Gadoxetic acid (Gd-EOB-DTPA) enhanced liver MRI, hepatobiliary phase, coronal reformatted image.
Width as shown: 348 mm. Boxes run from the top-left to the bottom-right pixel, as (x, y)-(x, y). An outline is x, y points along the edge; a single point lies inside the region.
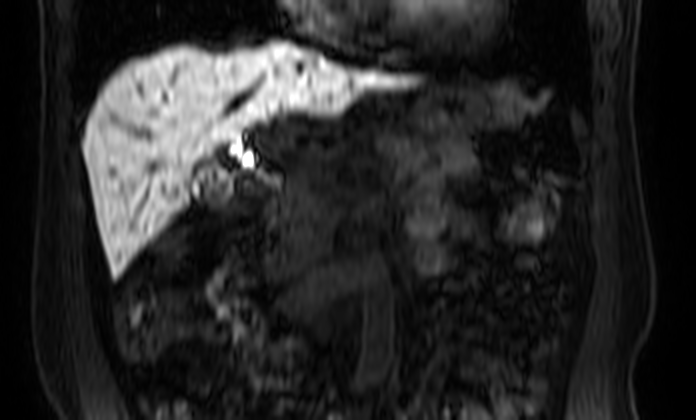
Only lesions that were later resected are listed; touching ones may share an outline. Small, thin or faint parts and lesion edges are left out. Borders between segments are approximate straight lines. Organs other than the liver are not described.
Segment II is seen at outline (274, 40) (298, 44) (305, 49) (299, 54) (312, 56) (315, 64) (388, 68) (408, 72) (419, 82) (404, 91) (371, 87) (359, 97) (360, 103) (343, 109) (346, 115) (283, 115) (270, 102) (276, 94). Segment IV is seen at outline (272, 40) (271, 86) (275, 89) (275, 94) (269, 102) (275, 111) (271, 113) (266, 123) (257, 123) (253, 130) (250, 131) (250, 97) (252, 93) (248, 90) (248, 81) (252, 78) (260, 57) (268, 50). Segment V is seen at outline (85, 148) (209, 148) (211, 158) (193, 163) (193, 178) (181, 181) (193, 189) (191, 206) (173, 213) (168, 231) (157, 231) (131, 251) (131, 266) (116, 279) (104, 262). Segment VIII lies at outline (263, 40) (271, 43) (247, 81) (249, 131) (239, 131) (234, 143) (86, 147) (82, 142) (100, 89) (117, 68) (143, 52) (156, 52) (165, 44) (204, 44) (205, 52) (238, 52) (245, 44).